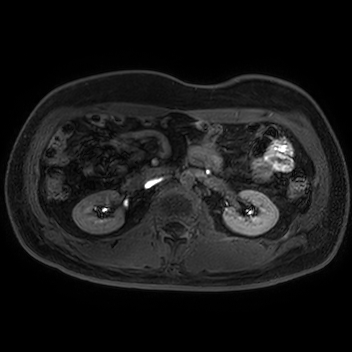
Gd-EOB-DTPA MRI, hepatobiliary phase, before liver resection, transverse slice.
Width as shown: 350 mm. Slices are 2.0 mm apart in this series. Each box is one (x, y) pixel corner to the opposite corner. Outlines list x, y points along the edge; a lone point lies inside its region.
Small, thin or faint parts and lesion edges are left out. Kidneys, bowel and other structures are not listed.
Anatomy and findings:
- Right paraspinal musculature: (84, 235) to (170, 268)
- Left paraspinal musculature: (178, 235) to (265, 271)